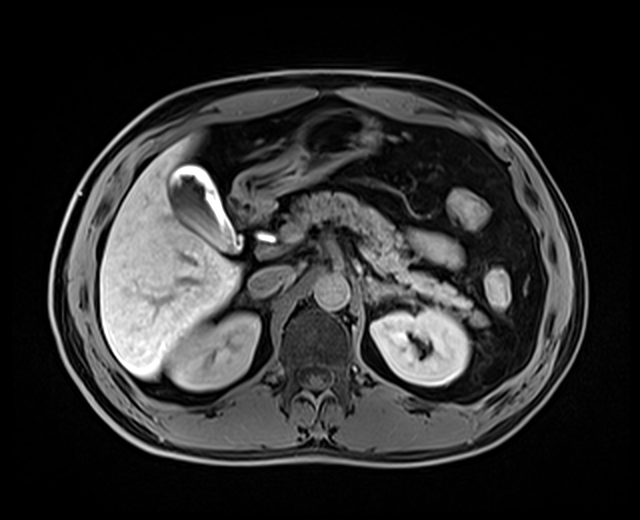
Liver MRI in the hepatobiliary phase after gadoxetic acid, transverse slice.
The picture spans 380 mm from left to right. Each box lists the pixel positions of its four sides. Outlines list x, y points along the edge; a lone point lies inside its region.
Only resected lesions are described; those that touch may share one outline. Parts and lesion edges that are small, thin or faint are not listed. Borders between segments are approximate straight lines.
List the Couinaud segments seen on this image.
Couinaud segments IV, V and VI.
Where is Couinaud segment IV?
Outline (186, 138) (193, 138) (193, 145) (189, 148) (189, 151) (171, 168) (171, 171) (165, 177) (160, 175) (157, 171) (154, 171) (151, 167) (148, 167) (160, 154) (163, 154) (168, 148) (171, 148) (174, 144) (177, 144).
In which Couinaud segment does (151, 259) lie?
Couinaud segment V.
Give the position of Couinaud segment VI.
Outline (222, 294) (229, 295) (219, 307) (200, 317) (177, 338) (163, 356) (157, 371) (149, 377) (132, 373) (116, 357) (104, 333) (102, 314).